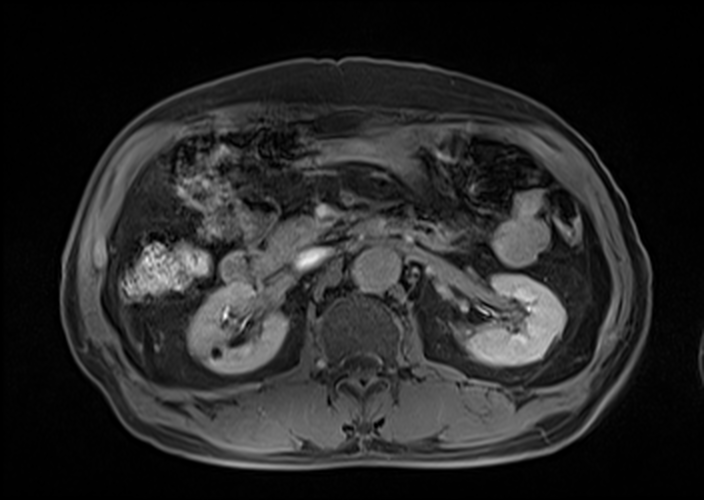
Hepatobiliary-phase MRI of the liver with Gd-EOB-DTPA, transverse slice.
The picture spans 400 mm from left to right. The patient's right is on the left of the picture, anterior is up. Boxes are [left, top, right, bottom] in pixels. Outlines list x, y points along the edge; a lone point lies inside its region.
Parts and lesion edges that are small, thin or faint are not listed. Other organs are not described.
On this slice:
- Right back muscle group (paraspinal): outline 286,388 323,388 330,404 340,398 351,400 359,417 353,425 343,426 345,441 333,449 320,449 304,439 289,453 246,453 218,429 216,416 224,408
- Left back muscle group (paraspinal): outline 428,384 462,392 493,392 507,398 519,412 517,429 507,439 463,447 444,447 446,442 439,437 409,445 382,439 382,422 370,419 374,400 387,396 399,404 404,388